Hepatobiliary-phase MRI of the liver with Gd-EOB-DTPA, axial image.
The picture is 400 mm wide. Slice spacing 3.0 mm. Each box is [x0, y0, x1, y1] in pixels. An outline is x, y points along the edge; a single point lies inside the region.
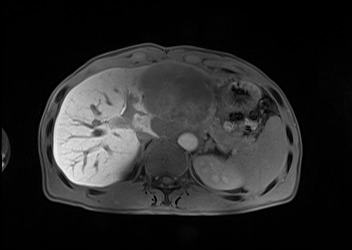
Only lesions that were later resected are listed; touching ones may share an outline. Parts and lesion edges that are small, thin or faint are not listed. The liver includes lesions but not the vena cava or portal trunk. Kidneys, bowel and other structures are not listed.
{"liver": "outline 159,61 185,62 209,73 214,79 216,82 214,85 216,110 208,124 196,130 181,131 171,136 157,134 153,136 144,132 140,127 136,136 139,142 138,150 118,180 106,186 91,186 71,181 59,168 53,154 55,121 65,96 83,80 108,68 145,66", "spleen": "outline 271,117 278,117 281,124 280,163 272,176 263,184 246,185 240,170 237,168 237,161 256,147 264,134 267,121", "hepatic lesion": "outline 163,61 172,61 196,68 208,73 212,78 216,110 203,125 171,136 160,136 151,130 150,120 154,115 147,110 142,100 142,95 138,89 139,79 150,66; measuring 95 mm on this slice; hypointense to the surrounding liver"}